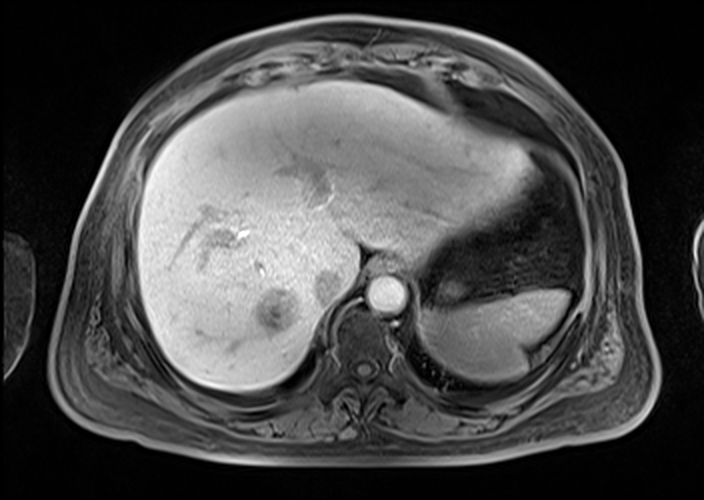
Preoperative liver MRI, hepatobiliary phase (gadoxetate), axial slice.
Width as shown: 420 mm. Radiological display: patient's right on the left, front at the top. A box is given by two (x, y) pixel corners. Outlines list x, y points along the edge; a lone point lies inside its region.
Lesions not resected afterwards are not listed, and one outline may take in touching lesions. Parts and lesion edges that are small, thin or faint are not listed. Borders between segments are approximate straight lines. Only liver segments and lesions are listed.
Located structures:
- Couinaud segment I: (320, 238)-(359, 289)
- Couinaud segment II: (318, 80)-(531, 263)
- Couinaud segment IV: outline (316, 82) (319, 82) (317, 89) (323, 135) (339, 234) (339, 237) (328, 239) (319, 251) (275, 219) (270, 219) (234, 195) (233, 191) (214, 183) (171, 151) (162, 149) (192, 118) (230, 98) (274, 86) (299, 88)
- Couinaud segment VII: (146, 294)-(323, 387)
- Couinaud segment VIII: outline (162, 150) (171, 152) (214, 184) (233, 192) (234, 196) (313, 246) (321, 254) (323, 262) (315, 280) (315, 293) (146, 311) (138, 277) (138, 218) (152, 169) (150, 166)
- Lesion: (254, 288)-(303, 333); in Couinaud segment VII; longest diameter 31 mm here